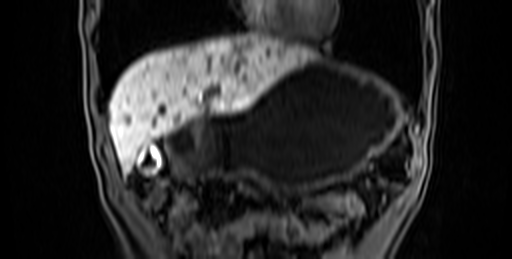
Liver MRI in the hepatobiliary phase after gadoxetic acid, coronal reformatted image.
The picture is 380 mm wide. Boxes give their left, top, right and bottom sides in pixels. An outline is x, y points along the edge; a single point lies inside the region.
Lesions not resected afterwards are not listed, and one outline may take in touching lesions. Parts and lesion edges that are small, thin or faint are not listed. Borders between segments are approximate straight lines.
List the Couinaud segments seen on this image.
Segments II, III, IV, V and VIII.
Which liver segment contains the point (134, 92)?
Segment VIII (right anterior section, superior).